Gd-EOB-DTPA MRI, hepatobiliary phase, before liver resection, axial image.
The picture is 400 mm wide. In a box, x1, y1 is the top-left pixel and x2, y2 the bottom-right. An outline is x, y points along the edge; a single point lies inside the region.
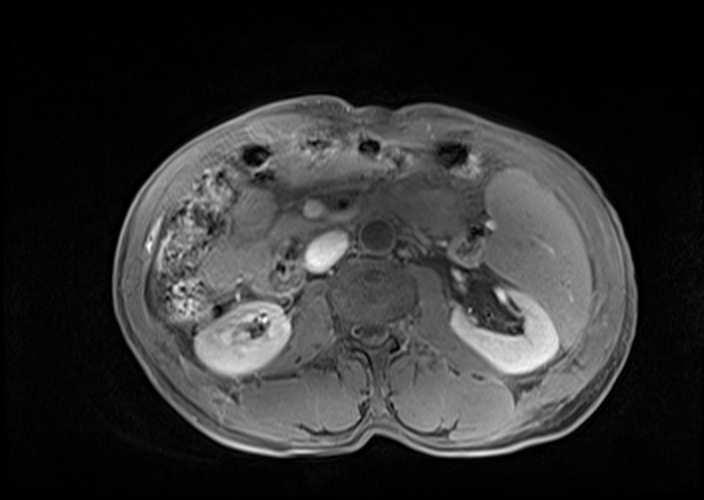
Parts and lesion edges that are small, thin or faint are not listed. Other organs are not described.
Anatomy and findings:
- Spleen: x1=486 y1=166 x2=589 y2=349
- Right back muscle group (paraspinal): x1=240 y1=362 x2=363 y2=439
- Left back muscle group (paraspinal): x1=386 y1=354 x2=507 y2=441